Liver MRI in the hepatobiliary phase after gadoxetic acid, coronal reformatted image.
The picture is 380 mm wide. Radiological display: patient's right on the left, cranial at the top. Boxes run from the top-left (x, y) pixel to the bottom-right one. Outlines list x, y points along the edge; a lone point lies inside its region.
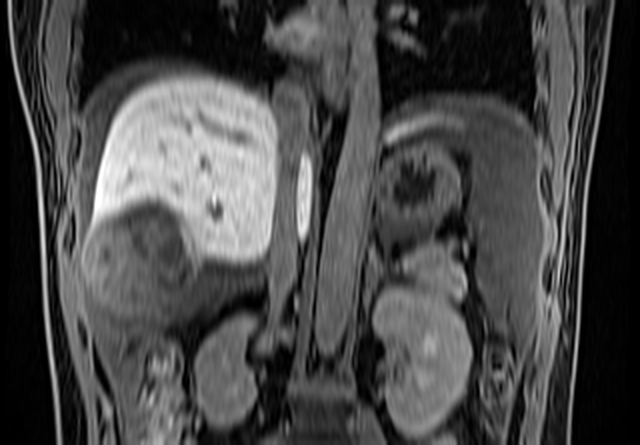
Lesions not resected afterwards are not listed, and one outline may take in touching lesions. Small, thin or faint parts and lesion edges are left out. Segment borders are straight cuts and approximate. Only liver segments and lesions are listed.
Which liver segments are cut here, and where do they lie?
Segment I lies at (296, 157) to (311, 237). Segment II lies at (432, 118). Segment V is seen at (82, 202) to (273, 323). Segment VIII: (96, 71) to (277, 201). Focal liver lesion: (82, 192) to (195, 323), located in segment V, longest diameter 88 mm here, hypointense to the surrounding liver.